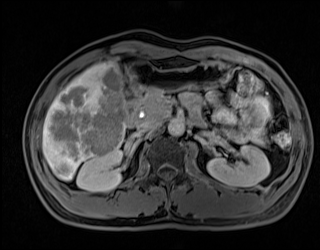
Gd-EOB-DTPA MRI, hepatobiliary phase, before liver resection, axial slice.
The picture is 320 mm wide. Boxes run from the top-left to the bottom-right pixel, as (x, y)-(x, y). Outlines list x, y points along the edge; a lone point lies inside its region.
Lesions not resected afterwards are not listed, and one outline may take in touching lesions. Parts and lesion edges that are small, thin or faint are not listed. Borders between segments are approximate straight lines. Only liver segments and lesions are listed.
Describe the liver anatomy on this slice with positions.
Segment V is seen at outline (106, 61) (112, 61) (118, 64) (121, 69) (120, 73) (123, 79) (122, 83) (129, 109) (123, 139) (43, 141) (44, 122) (54, 100) (80, 74). Segment VI: outline (94, 141) (122, 142) (117, 148) (105, 155) (95, 155) (79, 163) (69, 178) (58, 176) (44, 154) (43, 142). The hepatic lesion lies at outline (117, 64) (121, 69) (129, 109) (122, 140) (105, 155) (91, 153) (80, 158) (69, 176) (56, 174) (43, 148) (44, 122) (50, 110) (59, 101) (61, 92) (79, 84) (90, 88) (87, 101) (97, 105) (99, 78), located in segment V, partly also segment VI, longest diameter 127 mm here.